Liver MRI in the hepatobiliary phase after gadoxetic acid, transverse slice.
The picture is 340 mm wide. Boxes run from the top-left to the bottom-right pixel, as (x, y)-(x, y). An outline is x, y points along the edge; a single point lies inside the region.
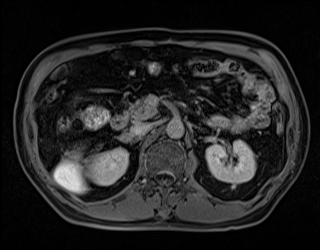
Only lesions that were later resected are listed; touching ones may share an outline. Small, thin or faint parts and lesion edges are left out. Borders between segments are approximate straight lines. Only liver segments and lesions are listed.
S6 is seen at outline (67, 159) (79, 164) (86, 187) (84, 191) (74, 192) (61, 185) (53, 177) (54, 169).
This slice passes through no resected lesion.